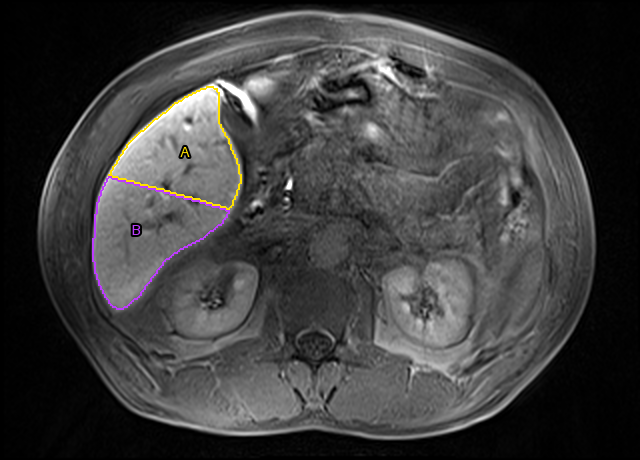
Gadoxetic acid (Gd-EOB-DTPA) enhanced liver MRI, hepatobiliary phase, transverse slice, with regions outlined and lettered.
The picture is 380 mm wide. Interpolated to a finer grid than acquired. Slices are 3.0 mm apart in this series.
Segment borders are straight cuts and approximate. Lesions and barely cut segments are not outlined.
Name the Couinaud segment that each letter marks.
A: Couinaud segment V
B: Couinaud segment VI